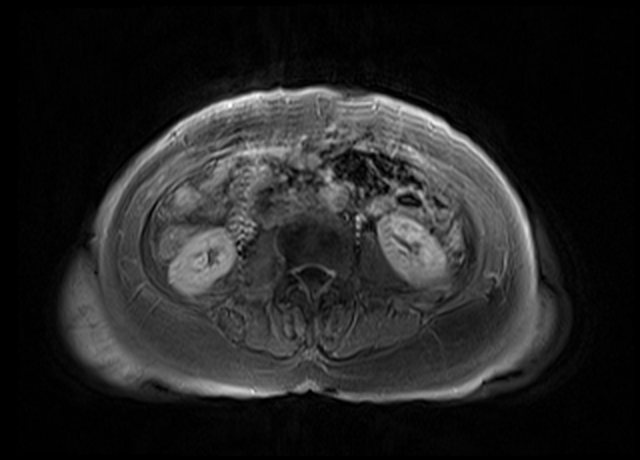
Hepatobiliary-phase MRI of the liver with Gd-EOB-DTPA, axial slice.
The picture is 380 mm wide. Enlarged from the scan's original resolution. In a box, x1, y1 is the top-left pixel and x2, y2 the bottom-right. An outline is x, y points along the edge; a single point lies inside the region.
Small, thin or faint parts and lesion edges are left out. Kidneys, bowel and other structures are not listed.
The right paraspinal muscle group (erector spinae) is seen at (254, 332). The left paraspinal muscle group (erector spinae) is seen at outline 370,302 381,302 394,314 415,312 419,316 417,331 391,345 370,345 345,357 330,357 322,349 322,340 328,337 330,320 338,314 351,312 354,322 363,322 362,310.